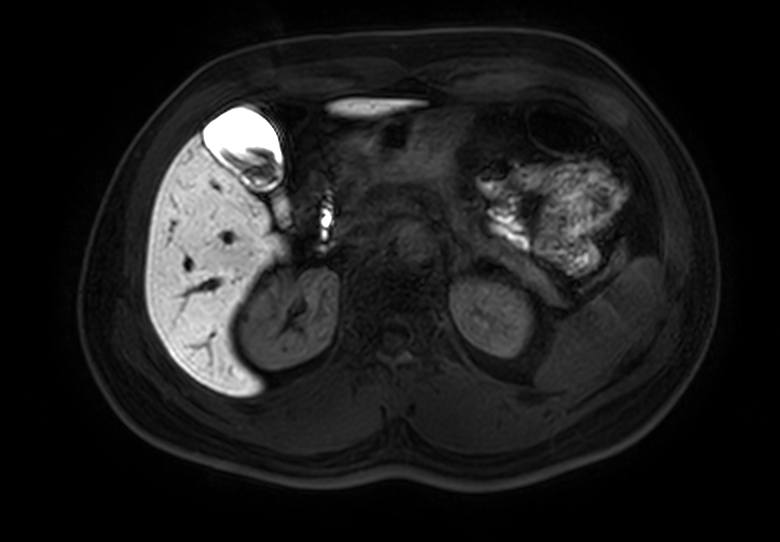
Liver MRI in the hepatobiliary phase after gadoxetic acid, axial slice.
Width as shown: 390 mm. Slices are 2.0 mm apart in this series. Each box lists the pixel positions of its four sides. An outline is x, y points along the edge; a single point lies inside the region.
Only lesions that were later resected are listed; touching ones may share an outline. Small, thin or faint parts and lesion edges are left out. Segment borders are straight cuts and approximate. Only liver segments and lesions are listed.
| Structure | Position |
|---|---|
| S3 | left=328, top=98, right=425, bottom=117 |
| S5 | left=142, top=138, right=279, bottom=291 |
| S6 | left=144, top=274, right=261, bottom=397 |